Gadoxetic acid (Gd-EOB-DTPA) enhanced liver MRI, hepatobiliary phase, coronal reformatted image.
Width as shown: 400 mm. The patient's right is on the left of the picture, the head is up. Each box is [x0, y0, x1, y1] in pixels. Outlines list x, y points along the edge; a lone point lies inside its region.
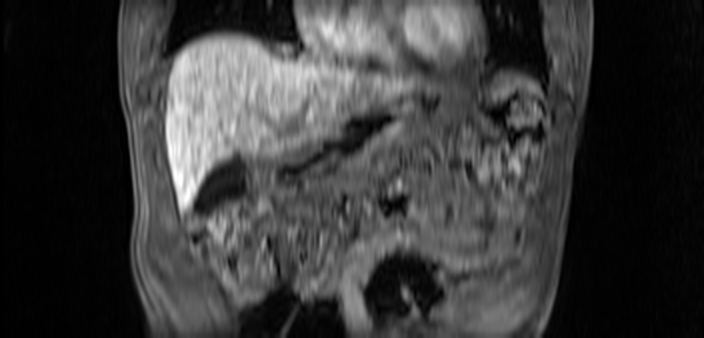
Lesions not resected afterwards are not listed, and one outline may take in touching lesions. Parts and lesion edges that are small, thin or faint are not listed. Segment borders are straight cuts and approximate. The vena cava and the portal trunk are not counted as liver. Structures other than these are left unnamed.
The liver lies at outline 227,32 233,37 252,37 283,63 332,63 335,69 362,69 365,74 400,74 413,80 413,88 359,110 334,136 323,136 306,147 281,147 269,157 244,157 242,152 219,157 201,175 189,209 179,210 166,141 170,75 178,54 191,42 224,37.
No lesion that was later resected is cut by this slice.